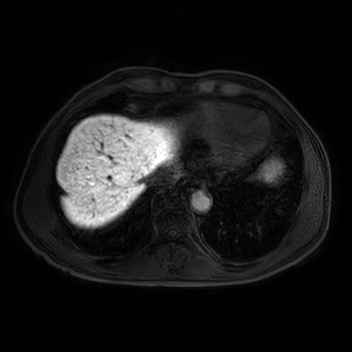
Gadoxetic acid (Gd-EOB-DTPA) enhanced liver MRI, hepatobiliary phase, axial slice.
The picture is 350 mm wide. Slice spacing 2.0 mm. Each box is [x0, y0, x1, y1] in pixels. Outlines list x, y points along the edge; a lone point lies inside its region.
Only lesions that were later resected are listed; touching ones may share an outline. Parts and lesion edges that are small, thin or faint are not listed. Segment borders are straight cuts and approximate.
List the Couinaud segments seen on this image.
Segments 2, 4, 7 and 8.
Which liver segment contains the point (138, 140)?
Segment 4.
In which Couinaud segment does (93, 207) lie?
Segment 7.
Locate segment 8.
Outline 80,124 103,142 151,170 138,181 110,183 78,190 65,190 57,178 57,166 70,134.